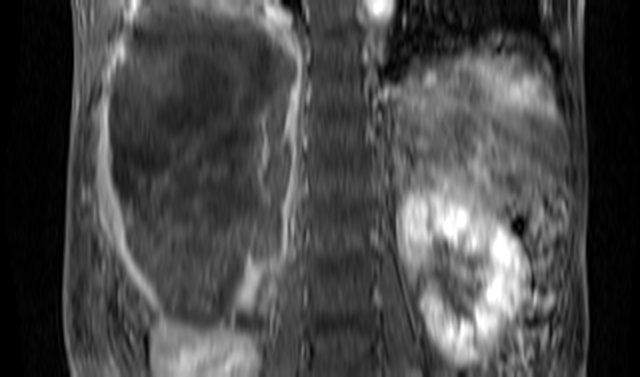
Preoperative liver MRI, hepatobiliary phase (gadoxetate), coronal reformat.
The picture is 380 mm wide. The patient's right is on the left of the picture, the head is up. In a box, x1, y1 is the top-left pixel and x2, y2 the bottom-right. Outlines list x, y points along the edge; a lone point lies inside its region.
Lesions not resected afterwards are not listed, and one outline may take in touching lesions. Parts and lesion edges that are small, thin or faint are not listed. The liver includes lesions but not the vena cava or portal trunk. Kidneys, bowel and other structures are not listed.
{"liver": "outline 126,0 279,0 299,30 295,128 301,139 291,160 295,210 283,231 289,245 261,287 237,301 253,307 253,318 273,319 262,335 189,335 171,329 168,317 155,323 152,301 120,269 118,242 96,198 94,154 102,66 124,22 and point (528, 86)", "spleen": "outline 443,106 554,106 569,160 565,175 560,182 486,187 508,169 496,158 425,158 431,141 445,153 478,153 508,139 454,134 442,122 450,116", "liver lesion": "outline 126,0 279,0 299,30 287,42 299,75 287,113 283,251 276,264 247,266 233,307 272,318 262,335 189,335 236,325 154,322 156,301 132,263 108,181 102,66; 215 mm across on this slice; hypointense to the surrounding liver"}